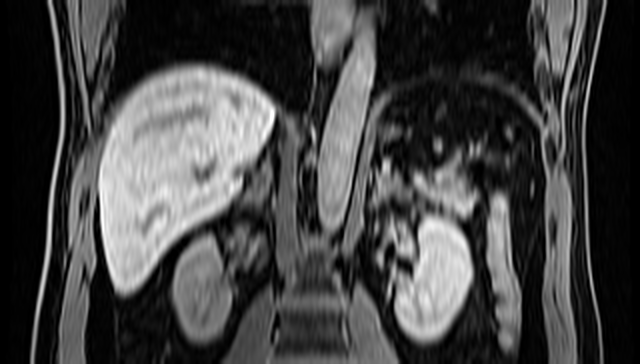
Hepatobiliary-phase MRI of the liver with Gd-EOB-DTPA, coronal reformat.
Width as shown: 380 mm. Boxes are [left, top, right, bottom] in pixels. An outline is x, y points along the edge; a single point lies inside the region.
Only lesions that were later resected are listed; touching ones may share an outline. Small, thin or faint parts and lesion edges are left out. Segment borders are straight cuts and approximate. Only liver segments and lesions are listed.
Segment V (right anterior section, inferior) lies at (130, 192). Segment VI (right posterior section, inferior) lies at (204, 188). Segment VII (right posterior section, superior) is seen at (230, 118). Segment VIII (right anterior section, superior) lies at (150, 127).
No resected lesion lies on this slice.